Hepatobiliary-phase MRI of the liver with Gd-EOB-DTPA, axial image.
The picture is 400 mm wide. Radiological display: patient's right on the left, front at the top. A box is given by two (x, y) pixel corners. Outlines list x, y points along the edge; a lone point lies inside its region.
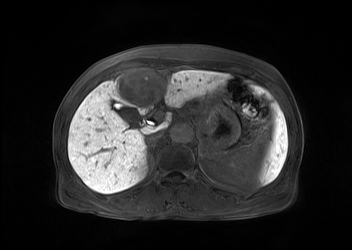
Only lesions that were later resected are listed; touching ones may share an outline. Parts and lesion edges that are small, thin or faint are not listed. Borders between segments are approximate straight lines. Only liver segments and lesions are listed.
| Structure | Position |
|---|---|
| segment 1 | outline (168, 114) (170, 115) (170, 120) (166, 127) (157, 129) (155, 132) (149, 134) (145, 134) (142, 132) (141, 130) (142, 127) (147, 125) (150, 125) (152, 126) (153, 128) (155, 127) (156, 128) (166, 119) (166, 117) |
| segment 3 | outline (181, 70) (204, 70) (228, 73) (232, 77) (227, 79) (223, 84) (211, 91) (185, 100) (179, 107) (172, 106) (166, 102) (164, 98) (163, 99) (171, 82) (172, 74) and outline (251, 84) (266, 90) (275, 99) (286, 124) (287, 152) (285, 159) (275, 178) (267, 184) (262, 184) (259, 174) (272, 140) (274, 112) (271, 106) (272, 101) (266, 98) (260, 90) (250, 88) |
| segment 4 | outline (132, 68) (152, 68) (166, 81) (166, 92) (162, 101) (153, 106) (144, 115) (139, 114) (138, 110) (134, 106) (118, 101) (102, 83) (105, 81) (113, 82) (119, 75) |
| segment 5 | outline (100, 84) (102, 84) (117, 100) (114, 100) (111, 98) (109, 100) (110, 108) (125, 122) (129, 129) (138, 130) (141, 133) (68, 138) (70, 125) (76, 111) (84, 99) |
| segment 6 | outline (137, 134) (142, 135) (145, 146) (145, 172) (142, 178) (124, 189) (106, 193) (90, 187) (76, 172) (69, 159) (69, 138) |
| liver lesion | outline (132, 68) (152, 68) (165, 79) (166, 93) (159, 104) (152, 107) (139, 107) (120, 100) (116, 96) (115, 88) (117, 81) (123, 74) (125, 74); in segment 4; 60 mm across on this slice; hypointense to the surrounding liver |